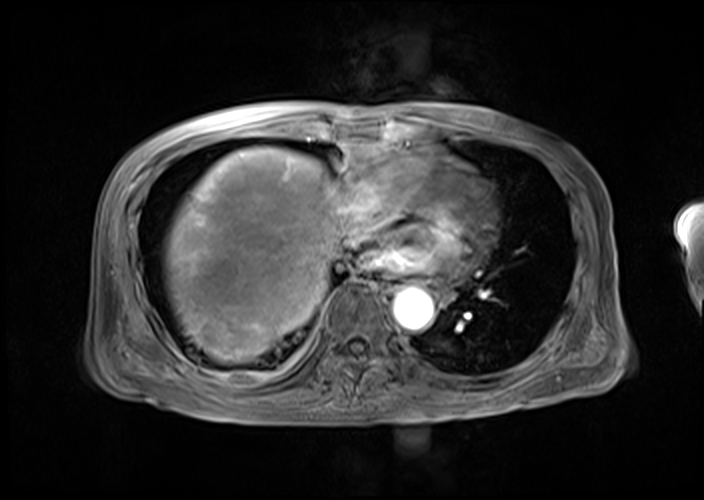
Gadoxetic acid (Gd-EOB-DTPA) enhanced liver MRI, hepatobiliary phase, axial image.
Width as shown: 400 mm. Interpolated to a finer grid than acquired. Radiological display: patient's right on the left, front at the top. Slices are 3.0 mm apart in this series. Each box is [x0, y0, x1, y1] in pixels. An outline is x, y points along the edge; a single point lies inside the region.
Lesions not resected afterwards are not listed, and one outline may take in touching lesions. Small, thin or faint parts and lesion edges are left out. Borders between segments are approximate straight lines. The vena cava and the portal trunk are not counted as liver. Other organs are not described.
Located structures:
- Liver: outline 254,146 275,146 317,166 335,200 337,247 331,260 329,287 311,317 303,325 282,333 261,355 241,363 224,363 210,357 194,343 180,323 168,295 164,244 182,202 206,170 224,156
- Liver lesion: outline 234,164 301,170 323,186 327,194 327,203 319,220 323,245 307,307 241,355 216,351 200,339 198,322 188,303 182,279 184,232 196,210 200,213 216,174; lying in Couinaud segment VIII, extending into Couinaud segment VII; 114 mm across on this slice